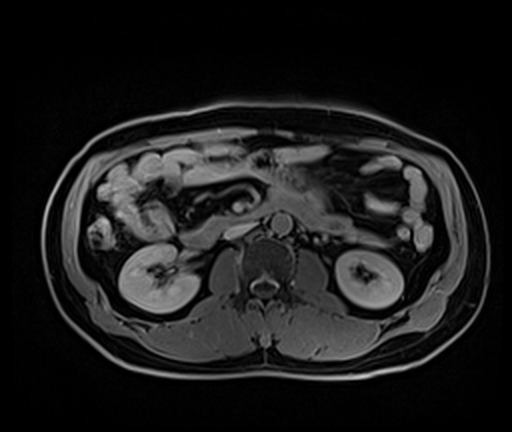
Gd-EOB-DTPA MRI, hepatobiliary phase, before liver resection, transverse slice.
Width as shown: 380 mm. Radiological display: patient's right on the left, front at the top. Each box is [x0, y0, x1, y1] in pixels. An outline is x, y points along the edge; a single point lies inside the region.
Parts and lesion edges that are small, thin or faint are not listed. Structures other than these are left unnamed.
The right paraspinal muscle group lies at [152, 310, 261, 363]. The left paraspinal muscle group occupies [270, 306, 379, 359].